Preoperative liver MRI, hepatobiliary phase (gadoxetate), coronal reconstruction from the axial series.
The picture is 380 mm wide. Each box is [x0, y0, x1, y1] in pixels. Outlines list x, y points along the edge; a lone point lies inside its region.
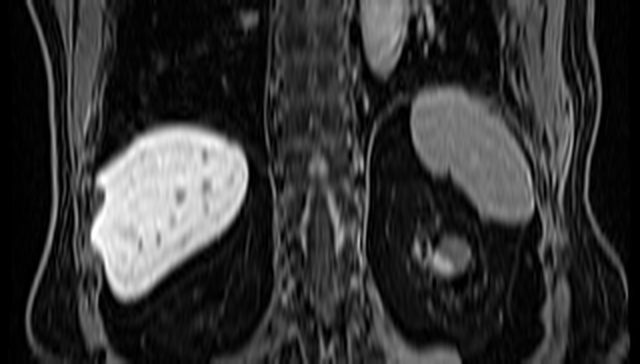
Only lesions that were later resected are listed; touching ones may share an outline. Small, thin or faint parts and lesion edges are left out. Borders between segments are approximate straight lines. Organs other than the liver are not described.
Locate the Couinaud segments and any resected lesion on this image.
Segment VI (right posterior section, inferior): outline 107,166 246,166 247,195 235,213 235,221 229,223 218,242 211,242 196,257 167,272 136,302 121,302 108,286 100,254 90,241 92,218 104,200 94,185 96,173 99,167. Segment VII (right posterior section, superior): outline 159,126 208,126 210,131 222,131 231,142 239,142 245,165 108,165 120,147 132,145 132,137 144,137 147,131 157,131.